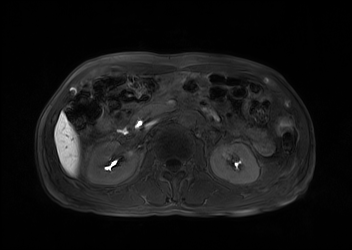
Hepatobiliary-phase MRI of the liver with Gd-EOB-DTPA, axial image.
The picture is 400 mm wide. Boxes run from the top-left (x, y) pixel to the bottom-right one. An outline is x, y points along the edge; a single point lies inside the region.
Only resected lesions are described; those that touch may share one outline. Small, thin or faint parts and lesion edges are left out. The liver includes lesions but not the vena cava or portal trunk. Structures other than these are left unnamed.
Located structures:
- Liver: (54, 112) to (79, 175)
- Right paraspinal muscle group: (149, 190)
- Left paraspinal muscle group: (202, 191)
No resected lesion lies on this slice.